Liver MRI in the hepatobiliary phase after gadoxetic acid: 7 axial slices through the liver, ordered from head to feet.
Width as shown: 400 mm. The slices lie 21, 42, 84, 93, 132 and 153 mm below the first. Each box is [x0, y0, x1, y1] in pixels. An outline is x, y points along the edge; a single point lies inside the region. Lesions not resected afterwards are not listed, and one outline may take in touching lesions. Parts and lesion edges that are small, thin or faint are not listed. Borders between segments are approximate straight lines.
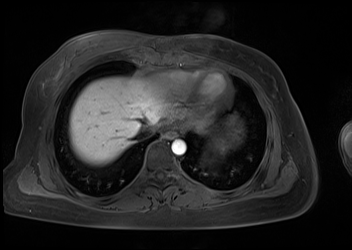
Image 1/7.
Seen here: Couinaud segments II, IV, VII and VIII.
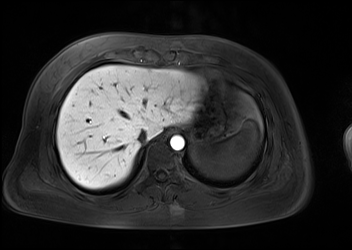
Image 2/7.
Seen here: Couinaud segments I, II, IV, VII and VIII.
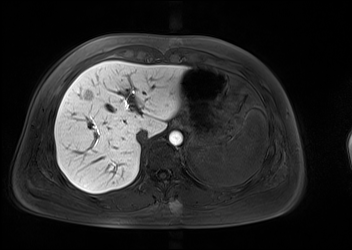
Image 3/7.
Seen here: Couinaud segments I, II, IV, VII and VIII. Lesion at [83, 89, 93, 101], in Couinaud segment VIII, measuring 15 mm on this slice, hypointense to the surrounding liver.
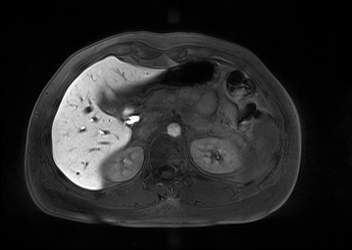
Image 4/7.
Seen here: Couinaud segments III, IV, V and VI.
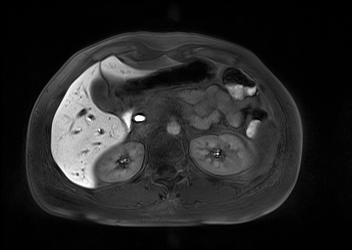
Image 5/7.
Seen here: Couinaud segments III, IV, V and VI.
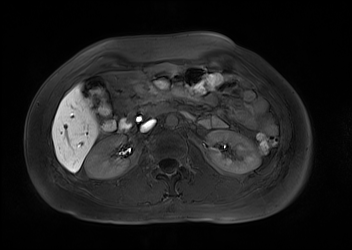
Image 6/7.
Seen here: Couinaud segments V and VI.
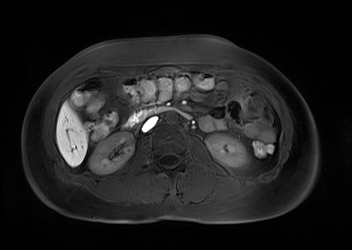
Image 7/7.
Seen here: the liver.
Summary: lesion in Couinaud segment VIII, up to 15 mm across; later resected. Pathology result on record: regenerative nodules.